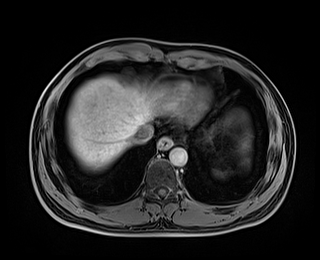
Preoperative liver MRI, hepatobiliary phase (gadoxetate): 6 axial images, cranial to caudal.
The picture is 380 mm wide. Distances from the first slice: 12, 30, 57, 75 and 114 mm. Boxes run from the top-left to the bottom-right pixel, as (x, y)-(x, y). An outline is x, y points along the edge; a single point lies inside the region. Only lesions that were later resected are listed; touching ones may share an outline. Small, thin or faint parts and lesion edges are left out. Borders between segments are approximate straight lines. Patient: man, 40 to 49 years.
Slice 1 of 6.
Cuts S2, S4, S7 and S8.
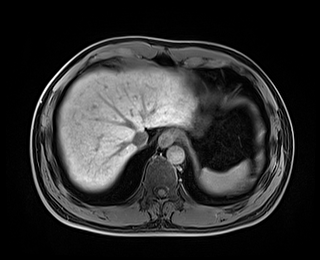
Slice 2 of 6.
Cuts S2, S4, S7 and S8.
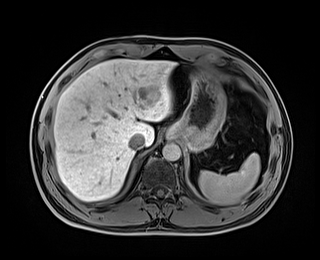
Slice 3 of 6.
Cuts S1, S2, S4, S7 and S8. Liver lesion at (138, 84)-(161, 110), lying in S2, 35 mm across on this slice.
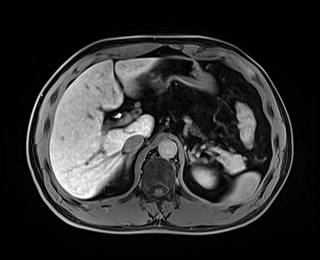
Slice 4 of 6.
Cuts S1, S3, S4, S5 and S6.
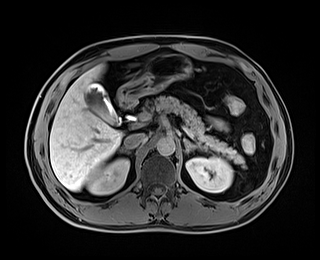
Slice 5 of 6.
Cuts S4, S5 and S6.
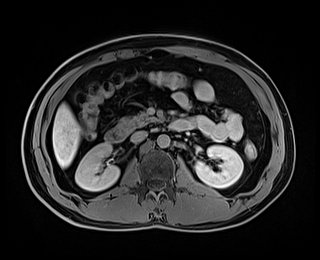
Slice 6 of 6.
Cuts the liver.
Impression: liver lesion in S2, extending into S3, up to 35 mm across; later resected. Pathology after resection: hepatocellular carcinoma. Pathology of the surrounding liver: fibrosis or cirrhosis.